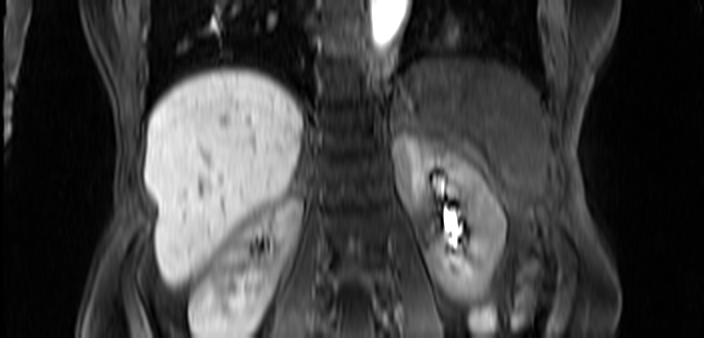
Hepatobiliary-phase MRI of the liver with Gd-EOB-DTPA, coronal reformatted image.
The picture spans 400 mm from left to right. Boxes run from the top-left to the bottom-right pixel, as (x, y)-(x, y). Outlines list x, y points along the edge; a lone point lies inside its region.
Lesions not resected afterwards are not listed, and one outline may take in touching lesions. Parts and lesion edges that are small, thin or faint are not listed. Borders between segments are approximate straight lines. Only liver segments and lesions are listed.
Segment VI (right posterior section, inferior): (144, 163)-(295, 284). Segment VII (right posterior section, superior): (148, 69)-(303, 163).
No lesion that was later resected is cut by this slice.